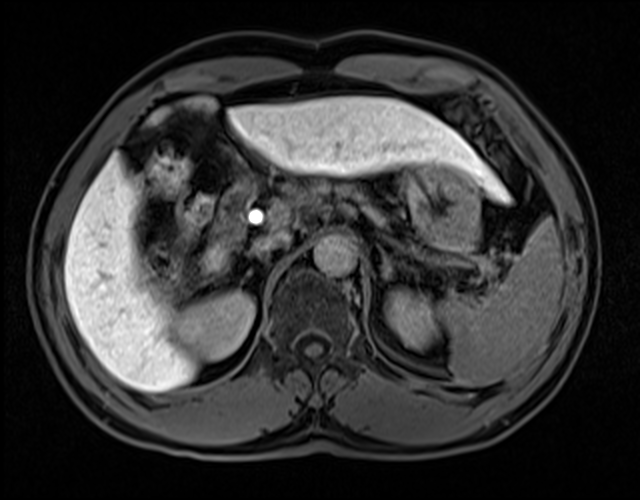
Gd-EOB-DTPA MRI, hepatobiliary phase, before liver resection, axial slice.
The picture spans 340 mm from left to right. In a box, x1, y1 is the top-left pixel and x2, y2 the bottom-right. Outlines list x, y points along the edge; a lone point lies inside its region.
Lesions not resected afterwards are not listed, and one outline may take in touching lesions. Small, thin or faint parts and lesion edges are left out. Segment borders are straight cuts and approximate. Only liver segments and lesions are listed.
{"segment III (left lateral section, inferior)": "outline 340,96 389,98 439,120 471,148 505,190 505,197 496,197 467,169 433,159 396,161 357,173 292,169 276,163 244,137 230,117 230,110 240,106 299,104", "segment V (right anterior section, inferior)": "outline 114,154 135,190 131,222 133,263 66,267 68,238 78,208 and outline 220,240 229,242 229,257 221,267 210,269 206,265 206,252 212,244", "segment VI (right posterior section, inferior)": "outline 114,264 133,264 139,285 165,310 165,339 193,366 187,381 161,391 134,387 114,375 96,357 78,329 66,293 66,268"}
No resected lesion lies on this slice.